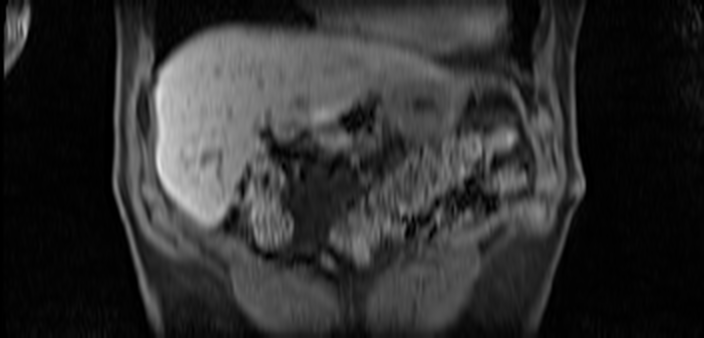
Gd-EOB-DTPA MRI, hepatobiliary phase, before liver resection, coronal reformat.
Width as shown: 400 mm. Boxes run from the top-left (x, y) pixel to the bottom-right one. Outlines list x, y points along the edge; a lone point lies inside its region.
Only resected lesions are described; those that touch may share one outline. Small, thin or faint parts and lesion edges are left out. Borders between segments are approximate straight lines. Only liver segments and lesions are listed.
{"segment II (left lateral section, superior)": "outline 318,37 354,37 357,42 384,42 387,48 409,48 421,58 432,58 435,67 430,73 399,78 390,89 371,89 364,99 298,99 316,61 314,43", "segment III (left lateral section, inferior)": "outline 291,100 354,100 355,104 341,110 339,120 331,120 328,126 299,126 296,131 283,131 278,122 284,120", "segment IV (left medial section)": "outline 213,26 304,32 317,40 305,88 277,122 279,141 241,170 231,204 215,217 217,225 199,226 184,210 184,175 168,167 168,91 158,85 160,70 180,48", "segment V (right anterior section, inferior)": "outline 158,121 167,121 167,167 178,169 183,175 183,210 178,202 172,199 170,191 164,188 158,172", "segment VIII (right anterior section, superior)": "outline 157,89 167,91 167,120 158,120 158,107 156,104"}